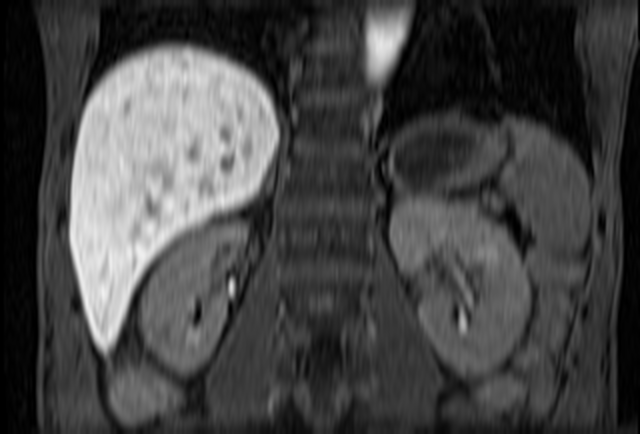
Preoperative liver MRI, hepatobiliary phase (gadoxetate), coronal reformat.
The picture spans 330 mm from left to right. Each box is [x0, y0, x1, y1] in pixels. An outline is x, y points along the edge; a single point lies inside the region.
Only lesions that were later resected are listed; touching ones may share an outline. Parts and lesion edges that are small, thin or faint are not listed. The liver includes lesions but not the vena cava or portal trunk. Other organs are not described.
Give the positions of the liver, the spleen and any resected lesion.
The liver lies at [66, 47, 279, 358]. The spleen lies at [502, 122, 589, 257].